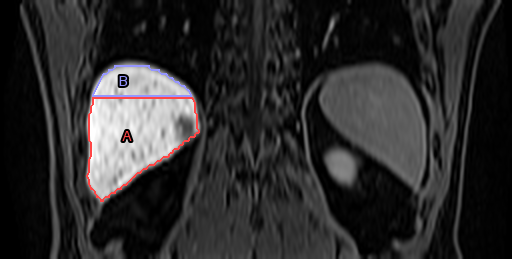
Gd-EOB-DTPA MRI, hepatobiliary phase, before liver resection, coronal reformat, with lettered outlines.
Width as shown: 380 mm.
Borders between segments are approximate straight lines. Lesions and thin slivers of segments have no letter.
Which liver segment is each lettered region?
A: segment 6
B: segment 7